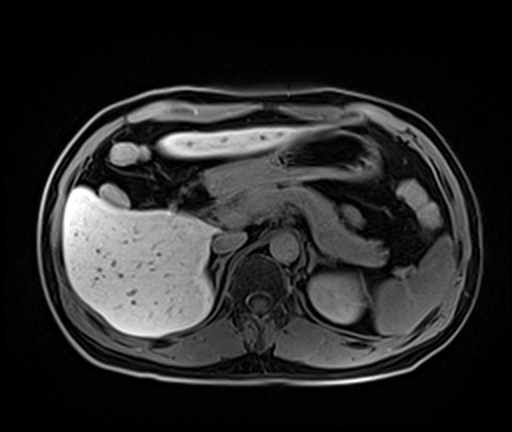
Preoperative liver MRI, hepatobiliary phase (gadoxetate), transverse slice.
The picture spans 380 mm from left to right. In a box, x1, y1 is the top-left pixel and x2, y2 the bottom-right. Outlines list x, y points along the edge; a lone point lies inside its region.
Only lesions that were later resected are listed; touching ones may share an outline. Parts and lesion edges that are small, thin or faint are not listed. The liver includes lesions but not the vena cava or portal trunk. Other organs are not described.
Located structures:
- Liver: x1=62 y1=186 x2=213 y2=337 and x1=154 y1=124 x2=343 y2=161
- Spleen: outline 444,238 449,240 451,269 449,279 439,297 405,333 396,335 378,331 374,312 376,296 382,284 409,278 422,265 432,248
No resected lesion lies on this slice.